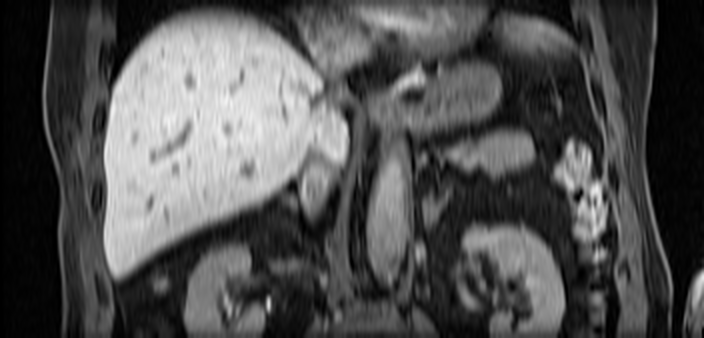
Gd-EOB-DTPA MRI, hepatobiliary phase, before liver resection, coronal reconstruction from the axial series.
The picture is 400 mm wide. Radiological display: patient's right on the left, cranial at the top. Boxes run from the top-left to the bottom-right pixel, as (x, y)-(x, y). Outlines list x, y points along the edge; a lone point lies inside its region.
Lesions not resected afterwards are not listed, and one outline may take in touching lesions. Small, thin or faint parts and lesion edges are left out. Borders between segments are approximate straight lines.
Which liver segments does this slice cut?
Segments 1, 2, 4, 5 and 8.
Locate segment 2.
(428, 68).
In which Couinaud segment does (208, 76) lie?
Segment 8.
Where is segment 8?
(104, 11)-(315, 142).
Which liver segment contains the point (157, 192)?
Segment 5.
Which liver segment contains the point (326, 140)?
Segment 1.